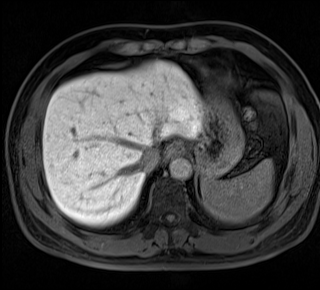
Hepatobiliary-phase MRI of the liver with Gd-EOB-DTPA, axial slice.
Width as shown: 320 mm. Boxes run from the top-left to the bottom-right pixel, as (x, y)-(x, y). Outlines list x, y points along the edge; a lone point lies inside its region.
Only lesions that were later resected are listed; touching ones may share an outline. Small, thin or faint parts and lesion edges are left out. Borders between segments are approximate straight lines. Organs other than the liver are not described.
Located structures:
- Segment II (left lateral section, superior): outline (155, 61) (163, 61) (175, 65) (191, 83) (202, 107) (200, 129) (193, 137) (178, 133) (163, 137) (153, 136) (144, 104) (138, 69) (145, 64)
- Segment IV (left medial section): outline (136, 69) (138, 71) (143, 104) (152, 133) (152, 142) (142, 152) (110, 133) (54, 93) (58, 88) (77, 78) (95, 73) (121, 73)
- Segment VII (right posterior section, superior): outline (136, 167) (143, 174) (143, 179) (133, 205) (121, 216) (106, 222) (88, 223) (70, 216) (60, 208) (50, 190)
- Segment VIII (right anterior section, superior): outline (53, 94) (107, 132) (141, 153) (137, 166) (50, 189) (43, 160) (43, 131) (47, 108)
- Focal liver lesion: outline (48, 157) (51, 157) (53, 159) (52, 160) (52, 162) (56, 167) (56, 175) (54, 177) (53, 177) (48, 171) (49, 165) (48, 164) (48, 162) (46, 160) (46, 159); lying in segment VIII; measuring 22 mm on this slice